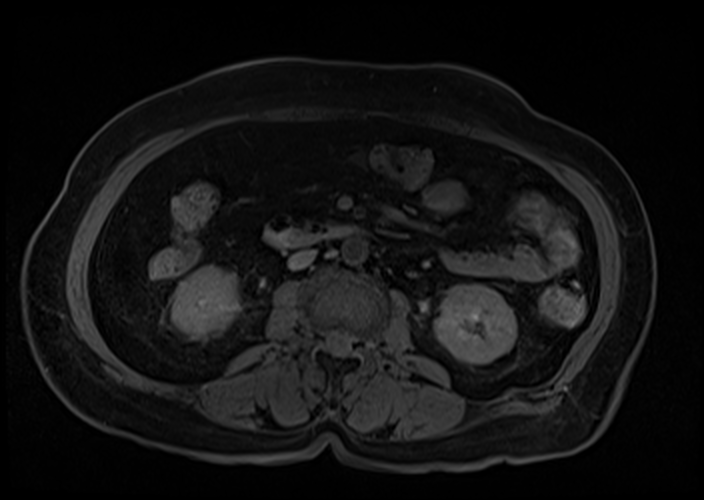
Liver MRI in the hepatobiliary phase after gadoxetic acid, transverse slice.
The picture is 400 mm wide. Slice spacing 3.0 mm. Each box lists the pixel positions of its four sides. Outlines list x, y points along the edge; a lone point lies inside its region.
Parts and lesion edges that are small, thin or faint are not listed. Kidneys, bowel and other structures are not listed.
The right paraspinal muscle group occupies left=202, top=362, right=321, bottom=425. The left paraspinal muscle group occupies left=342, top=374, right=463, bottom=437.